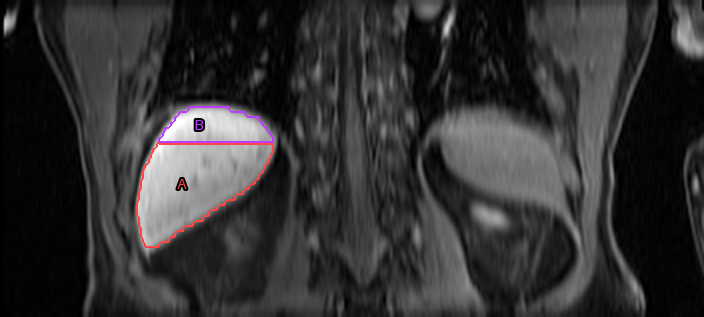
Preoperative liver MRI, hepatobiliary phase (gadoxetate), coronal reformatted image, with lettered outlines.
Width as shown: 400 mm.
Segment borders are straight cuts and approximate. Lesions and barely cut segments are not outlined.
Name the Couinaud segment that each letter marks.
A: segment 6
B: segment 7